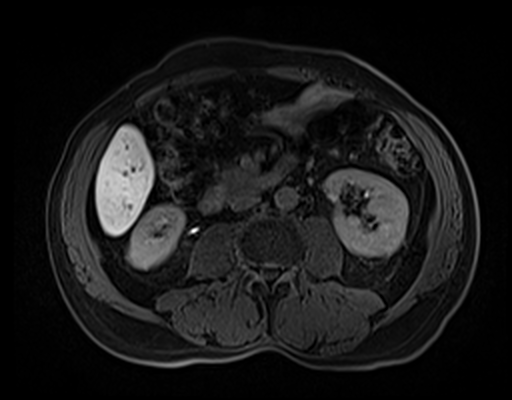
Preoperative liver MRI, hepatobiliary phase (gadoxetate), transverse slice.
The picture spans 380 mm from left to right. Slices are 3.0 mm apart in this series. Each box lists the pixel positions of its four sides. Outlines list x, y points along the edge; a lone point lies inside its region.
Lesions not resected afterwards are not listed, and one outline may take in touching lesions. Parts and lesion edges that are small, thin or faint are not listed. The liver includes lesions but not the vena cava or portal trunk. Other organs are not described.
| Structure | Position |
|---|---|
| liver | outline (124, 126) (139, 132) (151, 160) (153, 175) (143, 205) (131, 225) (121, 233) (108, 233) (98, 215) (96, 182) (102, 158) (116, 132) |
| right paraspinal muscle group (erector spinae) | outline (226, 292) (234, 298) (249, 294) (259, 304) (259, 333) (255, 339) (241, 345) (222, 345) (208, 329) (203, 332) (207, 336) (207, 347) (202, 347) (176, 331) (172, 314) (180, 306) (198, 296) (215, 300) |
| left paraspinal muscle group (erector spinae) | outline (298, 288) (304, 296) (309, 296) (313, 290) (322, 296) (337, 298) (355, 310) (367, 322) (365, 337) (345, 353) (322, 353) (324, 346) (319, 341) (307, 347) (286, 343) (274, 329) (274, 302) (278, 296) (281, 300) (282, 296) |
No lesion that was later resected is cut by this slice.